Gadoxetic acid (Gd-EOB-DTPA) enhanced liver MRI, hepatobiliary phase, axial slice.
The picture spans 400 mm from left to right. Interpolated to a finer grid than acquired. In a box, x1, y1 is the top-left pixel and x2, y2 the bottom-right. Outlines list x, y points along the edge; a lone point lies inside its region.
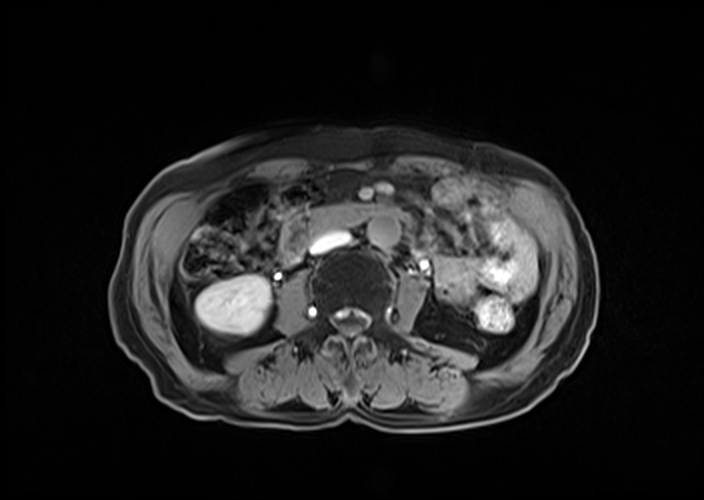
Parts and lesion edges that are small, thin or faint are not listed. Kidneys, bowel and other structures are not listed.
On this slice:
- Right paraspinal musculature: x1=238 y1=344 x2=339 y2=409
- Left paraspinal musculature: x1=362 y1=358 x2=469 y2=411